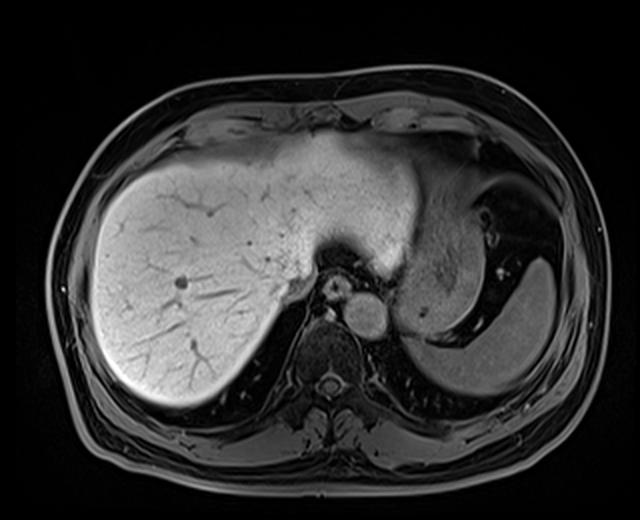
Liver MRI in the hepatobiliary phase after gadoxetic acid, transverse slice.
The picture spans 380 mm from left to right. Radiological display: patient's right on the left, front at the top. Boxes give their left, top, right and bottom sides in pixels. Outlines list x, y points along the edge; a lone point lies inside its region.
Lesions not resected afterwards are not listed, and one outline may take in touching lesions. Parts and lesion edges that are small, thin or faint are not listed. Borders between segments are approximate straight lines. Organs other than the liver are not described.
S2 lies at outline (318, 134) (337, 134) (353, 142) (358, 150) (397, 162) (407, 170) (415, 196) (413, 219) (407, 245) (391, 269) (378, 269) (355, 241) (330, 235) (315, 244) (311, 271) (305, 277) (298, 275) (276, 154) (294, 140). S4: outline (274, 156) (297, 258) (297, 275) (287, 283) (232, 261) (116, 201) (132, 182) (170, 164). S7 lies at outline (272, 302) (277, 302) (277, 311) (237, 373) (213, 395) (195, 403) (170, 405) (140, 395) (118, 377) (102, 351). S8 occupies outline (114, 202) (232, 262) (285, 284) (283, 293) (277, 301) (265, 305) (102, 349) (92, 313) (92, 282) (100, 228).
No lesion that was later resected is cut by this slice.